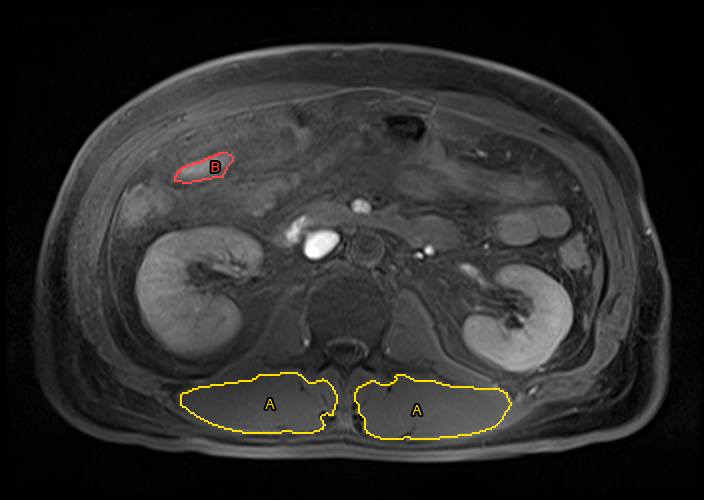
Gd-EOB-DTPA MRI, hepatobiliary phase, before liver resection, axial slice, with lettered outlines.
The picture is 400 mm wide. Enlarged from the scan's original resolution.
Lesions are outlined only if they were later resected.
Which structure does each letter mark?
A: paraspinal muscle group
B: liver